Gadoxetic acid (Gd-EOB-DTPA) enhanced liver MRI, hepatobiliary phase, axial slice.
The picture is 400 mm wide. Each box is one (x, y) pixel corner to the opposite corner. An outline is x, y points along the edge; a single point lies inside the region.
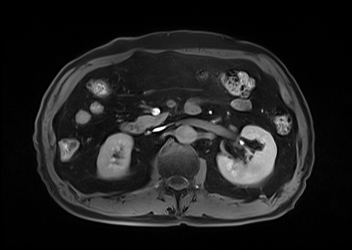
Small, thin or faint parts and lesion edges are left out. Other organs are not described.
The right back muscle group (paraspinal) occupies outline 151,192 156,193 158,202 162,202 163,198 172,199 175,209 173,210 169,206 167,214 153,214 151,210 142,214 118,214 102,212 92,206 93,201 121,201 125,198 145,197. Left back muscle group (paraspinal): outline 197,193 220,202 229,202 234,204 264,203 267,205 267,207 262,211 232,216 211,216 205,213 201,215 182,215 189,208 186,206 182,208 181,201 188,198 194,203.